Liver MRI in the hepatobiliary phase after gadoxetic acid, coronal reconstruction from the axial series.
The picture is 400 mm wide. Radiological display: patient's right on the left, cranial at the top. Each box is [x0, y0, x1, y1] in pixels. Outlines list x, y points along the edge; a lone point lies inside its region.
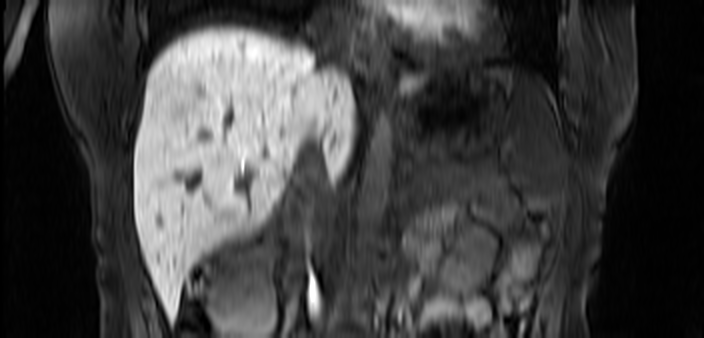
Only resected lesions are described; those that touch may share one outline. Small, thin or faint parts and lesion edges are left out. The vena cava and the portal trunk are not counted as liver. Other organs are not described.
{"liver": "[134, 21, 357, 326]", "spleen": "[512, 85, 559, 189]"}
No resected lesion lies on this slice.